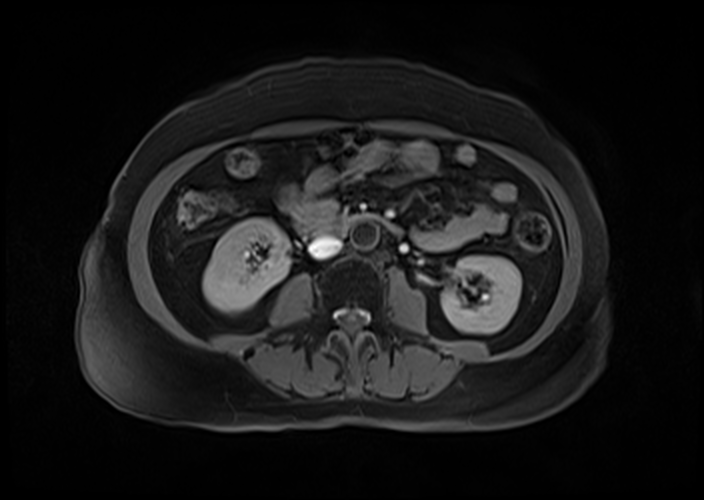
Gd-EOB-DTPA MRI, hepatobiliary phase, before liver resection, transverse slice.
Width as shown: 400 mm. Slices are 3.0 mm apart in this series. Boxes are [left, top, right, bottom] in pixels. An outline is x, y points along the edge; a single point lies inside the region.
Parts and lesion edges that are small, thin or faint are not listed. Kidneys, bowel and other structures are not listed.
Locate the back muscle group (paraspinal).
The right back muscle group (paraspinal) lies at [254, 342, 341, 395]. Left back muscle group (paraspinal): [372, 344, 455, 395].